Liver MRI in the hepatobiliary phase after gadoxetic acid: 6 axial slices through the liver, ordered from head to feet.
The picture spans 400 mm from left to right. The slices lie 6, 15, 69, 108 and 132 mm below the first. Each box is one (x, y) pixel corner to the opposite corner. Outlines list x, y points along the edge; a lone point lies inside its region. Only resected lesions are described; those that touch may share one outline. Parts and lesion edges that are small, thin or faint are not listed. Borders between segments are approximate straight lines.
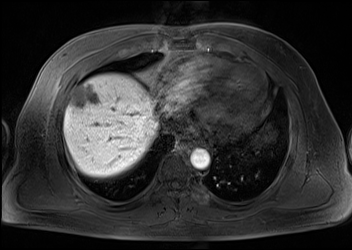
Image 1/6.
Shows segments IV, VII and VIII. Focal liver lesion at (70, 83) to (99, 109), lying in segment VIII, longest diameter 34 mm here, hypointense relative to the liver.
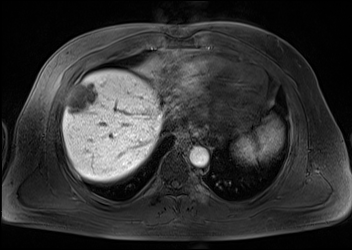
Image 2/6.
Shows segments IV, VII and VIII. Focal liver lesion at (66, 82) to (98, 114), lying in segment VIII, longest diameter 44 mm here, hypointense to the surrounding liver.
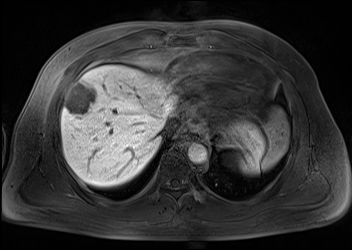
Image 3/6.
Shows segments II, IV, VII and VIII. Focal liver lesion at (65, 82) to (96, 114), lying in segment VIII, longest diameter 42 mm here, hypointense relative to the liver.
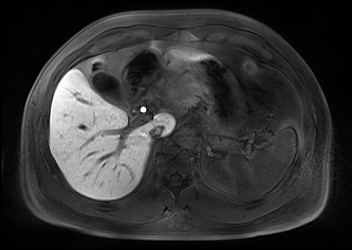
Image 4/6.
Shows segments I, III, V and VI.
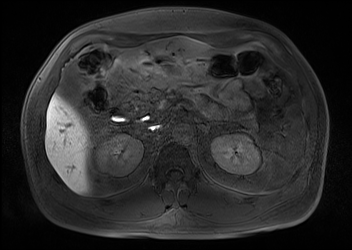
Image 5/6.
Shows segments V and VI.
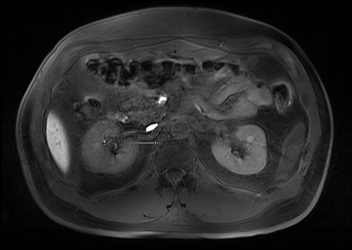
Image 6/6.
Shows the liver.
Overall: focal liver lesion in segment VIII, up to 44 mm across; later resected. Histology of the resected specimen: hepatocellular carcinoma.